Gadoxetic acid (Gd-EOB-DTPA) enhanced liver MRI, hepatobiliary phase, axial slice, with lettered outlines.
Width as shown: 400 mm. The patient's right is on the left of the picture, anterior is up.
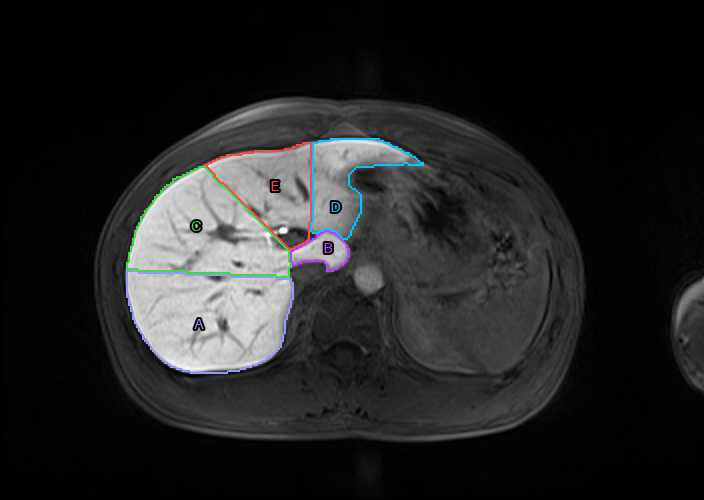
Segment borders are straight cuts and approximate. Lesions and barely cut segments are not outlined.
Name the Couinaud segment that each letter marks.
A: segment VII
B: segment I
C: segment VIII
D: segment III
E: segment IV